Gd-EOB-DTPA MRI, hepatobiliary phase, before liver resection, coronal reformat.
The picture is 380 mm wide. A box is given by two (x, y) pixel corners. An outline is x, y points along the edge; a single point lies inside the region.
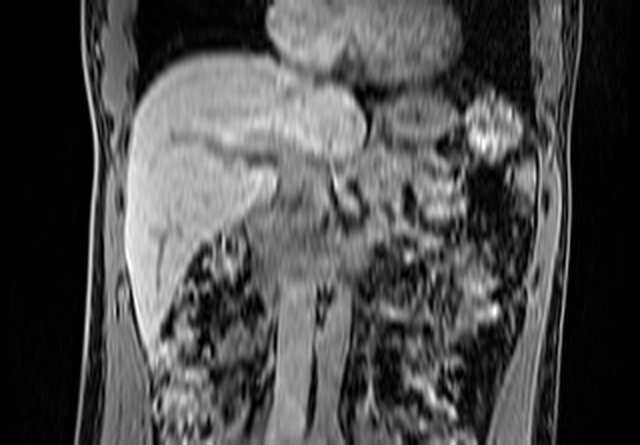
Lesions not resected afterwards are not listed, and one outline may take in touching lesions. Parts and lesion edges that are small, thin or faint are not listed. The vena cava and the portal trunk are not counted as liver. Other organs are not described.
Liver: outline (200, 51) (249, 51) (259, 61) (296, 71) (313, 91) (348, 86) (367, 130) (363, 150) (348, 161) (311, 156) (293, 141) (235, 151) (231, 162) (255, 167) (267, 163) (269, 175) (263, 180) (273, 195) (259, 201) (243, 221) (229, 221) (199, 244) (175, 284) (159, 337) (143, 343) (124, 241) (130, 122) (160, 72). The spleen is seen at outline (527, 162) (531, 163) (531, 170) (535, 173) (535, 175) (531, 178) (533, 185) (532, 186) (521, 186) (520, 183) (516, 180) (516, 173) (520, 170) (521, 167) (524, 167).
This slice passes through no resected lesion.